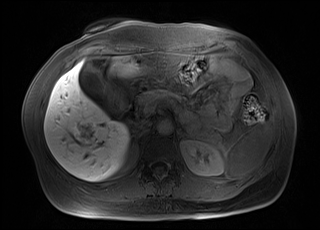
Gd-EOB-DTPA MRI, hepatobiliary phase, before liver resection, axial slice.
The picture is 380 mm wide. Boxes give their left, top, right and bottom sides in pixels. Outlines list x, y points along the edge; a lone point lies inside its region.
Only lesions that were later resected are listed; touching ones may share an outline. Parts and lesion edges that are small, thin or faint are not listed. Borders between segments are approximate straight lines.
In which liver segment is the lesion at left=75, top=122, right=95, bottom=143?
Segments 5 and 6.
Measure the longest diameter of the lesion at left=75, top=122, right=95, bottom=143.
About 30 mm.
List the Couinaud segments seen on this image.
Segments 5 and 6.
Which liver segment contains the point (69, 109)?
Segment 5.